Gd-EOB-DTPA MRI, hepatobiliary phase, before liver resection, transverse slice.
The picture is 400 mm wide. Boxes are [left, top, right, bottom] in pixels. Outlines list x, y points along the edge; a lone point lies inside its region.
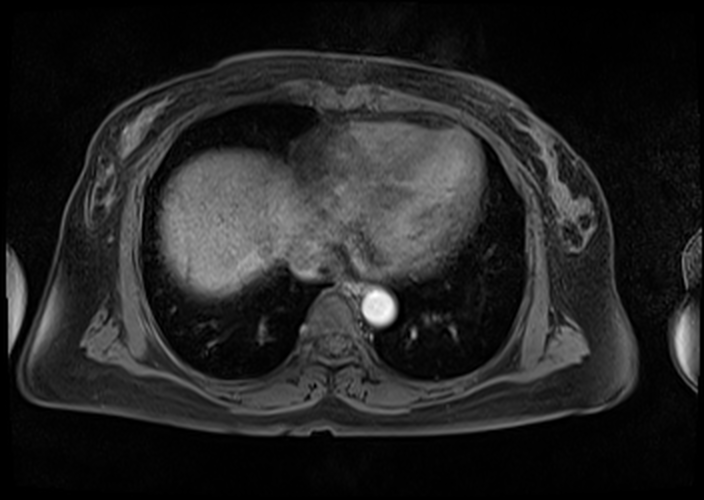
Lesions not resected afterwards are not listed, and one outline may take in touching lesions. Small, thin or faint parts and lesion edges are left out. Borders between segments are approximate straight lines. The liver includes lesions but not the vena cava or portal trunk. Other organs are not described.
The liver occupies [160, 154, 295, 291].
No resected lesion lies on this slice.